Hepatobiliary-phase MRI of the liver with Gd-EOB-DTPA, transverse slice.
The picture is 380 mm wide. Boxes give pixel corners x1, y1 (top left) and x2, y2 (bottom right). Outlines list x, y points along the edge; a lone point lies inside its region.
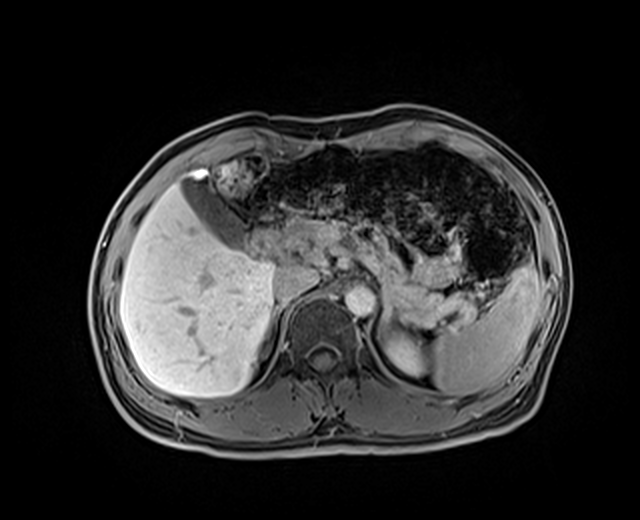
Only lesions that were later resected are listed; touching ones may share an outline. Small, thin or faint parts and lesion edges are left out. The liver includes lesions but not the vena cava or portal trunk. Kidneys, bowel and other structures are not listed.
Findings:
- Liver: outline 174,182 179,184 181,195 193,215 228,248 245,254 250,260 269,260 275,264 271,278 273,309 269,314 267,335 257,352 255,373 239,393 188,397 166,391 146,379 128,347 120,313 124,266 138,226 156,200
- Spleen: outline 520,268 533,268 537,274 535,313 523,345 489,381 469,391 446,391 436,377 436,340 452,332 461,332 483,318
No lesion that was later resected is cut by this slice.